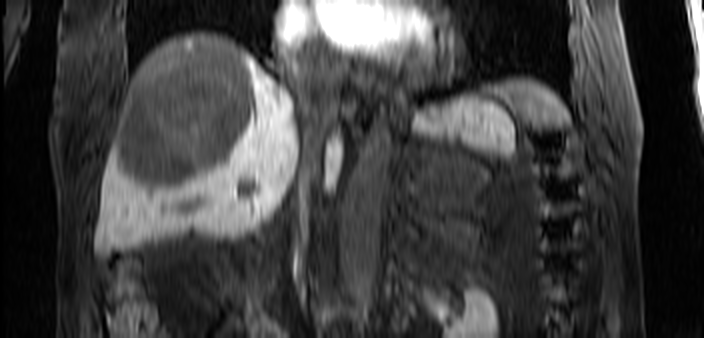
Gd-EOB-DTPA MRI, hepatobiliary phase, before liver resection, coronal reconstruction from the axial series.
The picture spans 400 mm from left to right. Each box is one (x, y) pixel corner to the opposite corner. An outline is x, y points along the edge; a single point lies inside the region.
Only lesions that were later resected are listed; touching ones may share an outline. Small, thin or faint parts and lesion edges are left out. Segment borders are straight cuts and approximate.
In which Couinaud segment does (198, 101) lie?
S8.
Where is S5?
(94, 169) to (295, 258).
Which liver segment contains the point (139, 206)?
S5.
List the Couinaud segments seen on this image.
S1, S2, S5 and S8.
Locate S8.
(106, 32) to (297, 168).
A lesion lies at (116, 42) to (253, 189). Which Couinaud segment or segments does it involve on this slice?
S8.
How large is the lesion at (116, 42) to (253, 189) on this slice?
About 95 mm.
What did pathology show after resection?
Hepatocellular carcinoma.